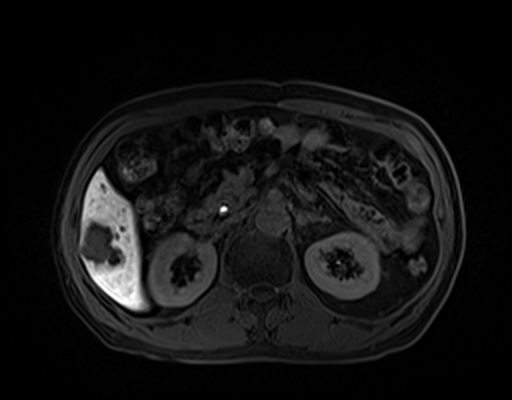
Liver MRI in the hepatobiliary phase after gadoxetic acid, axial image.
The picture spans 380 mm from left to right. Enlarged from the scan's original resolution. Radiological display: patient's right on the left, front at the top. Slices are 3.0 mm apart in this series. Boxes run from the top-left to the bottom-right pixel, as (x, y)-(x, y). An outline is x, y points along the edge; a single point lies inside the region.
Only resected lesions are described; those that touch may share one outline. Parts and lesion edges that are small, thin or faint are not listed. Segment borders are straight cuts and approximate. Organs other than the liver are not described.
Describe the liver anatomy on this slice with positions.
Segment V lies at (107, 231). Segment VI lies at (120, 277). The focal liver lesion lies at (82, 222)-(125, 269), located in segment V with extension into segment VI, measuring 40 mm on this slice, darker than the surrounding parenchyma.